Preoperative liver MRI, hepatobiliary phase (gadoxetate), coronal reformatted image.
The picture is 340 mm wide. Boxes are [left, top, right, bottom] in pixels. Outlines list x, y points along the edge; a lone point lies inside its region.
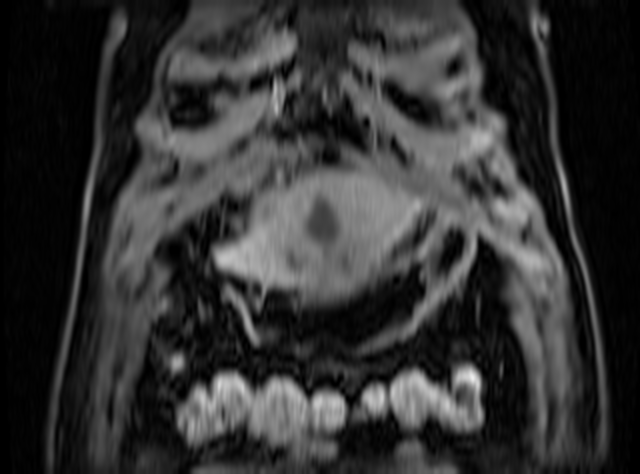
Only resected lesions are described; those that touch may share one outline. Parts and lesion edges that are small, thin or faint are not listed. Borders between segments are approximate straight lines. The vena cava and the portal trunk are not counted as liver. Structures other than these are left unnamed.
The liver is seen at outline 311,171 378,171 381,178 395,179 385,185 387,191 419,192 415,222 377,274 365,275 352,289 263,289 260,282 247,282 244,275 217,269 212,251 227,237 240,235 240,225 250,215 244,205 262,204 263,191 292,191. The focal liver lesion is seen at outline 315,191 330,191 335,199 335,209 339,212 339,241 333,245 330,262 326,261 320,245 315,243 312,236 307,236 302,228 302,218 308,217 312,209 308,199 313,197, lying in segment III, measuring 39 mm on this slice, darker than the surrounding parenchyma.